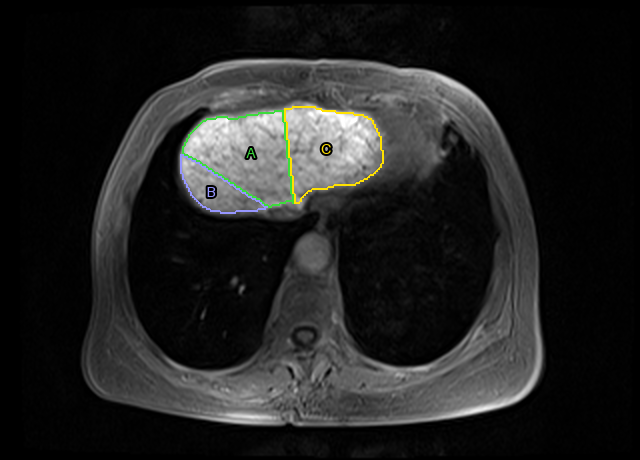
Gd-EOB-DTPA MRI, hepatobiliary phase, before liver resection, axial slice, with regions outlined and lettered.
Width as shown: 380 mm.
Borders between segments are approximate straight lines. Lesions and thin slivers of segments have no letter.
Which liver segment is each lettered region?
A: segment 4
B: segment 8
C: segment 2